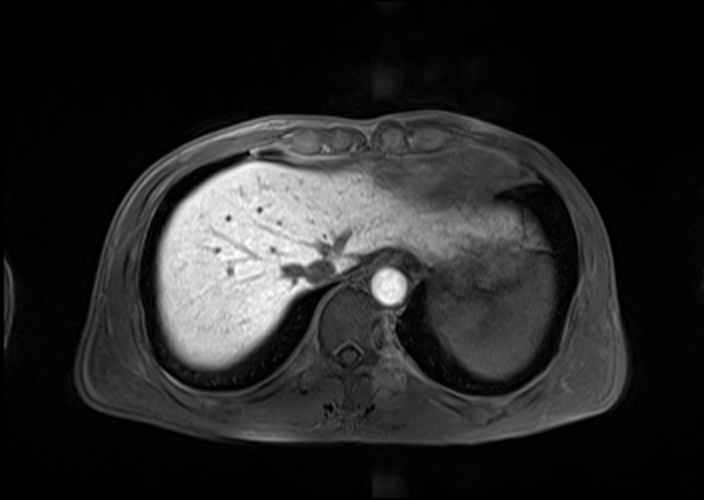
Gadoxetic acid (Gd-EOB-DTPA) enhanced liver MRI, hepatobiliary phase, axial slice.
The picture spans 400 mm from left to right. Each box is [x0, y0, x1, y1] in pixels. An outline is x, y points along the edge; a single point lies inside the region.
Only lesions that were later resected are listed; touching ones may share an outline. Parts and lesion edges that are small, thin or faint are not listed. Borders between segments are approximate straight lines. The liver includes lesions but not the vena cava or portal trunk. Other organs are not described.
Liver: outline 244,160 357,170 424,210 509,202 535,218 549,249 490,237 430,265 407,249 382,247 356,255 357,265 343,273 318,259 301,274 309,285 241,357 221,367 192,365 174,349 162,317 158,240 194,186. The spleen occupies outline 538,274 551,280 553,293 549,315 535,345 507,373 472,369 452,349 450,334 457,330 470,340 483,340 492,332 503,330 518,307 520,288 527,288.